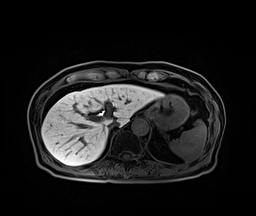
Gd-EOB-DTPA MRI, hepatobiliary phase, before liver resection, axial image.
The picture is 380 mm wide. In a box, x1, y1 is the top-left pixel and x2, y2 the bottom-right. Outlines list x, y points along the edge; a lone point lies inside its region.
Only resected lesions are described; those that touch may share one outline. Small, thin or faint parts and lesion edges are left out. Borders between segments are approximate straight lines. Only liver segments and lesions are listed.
Anatomy and findings:
- Segment I: outline 119,116 123,116 124,117 129,118 129,120 125,124 124,124 121,126 120,124 117,121 117,117 118,117
- Segment II: outline 115,84 138,86 157,91 161,93 162,95 149,101 136,110 129,117 123,115 116,116 114,114 116,108 109,99 106,87 107,85
- Segment IV: outline 102,86 105,86 109,100 106,100 99,109 94,109 78,97 72,93 70,93 82,91 89,88
- Segment V: outline 68,94 72,94 94,110 86,113 85,116 89,121 100,123 104,120 109,120 110,122 106,125 43,125 44,120 51,108 60,99
- Segment VI: outline 43,126 106,126 107,135 104,146 99,155 95,159 78,165 70,165 59,160 46,147 42,136
No lesion that was later resected is cut by this slice.